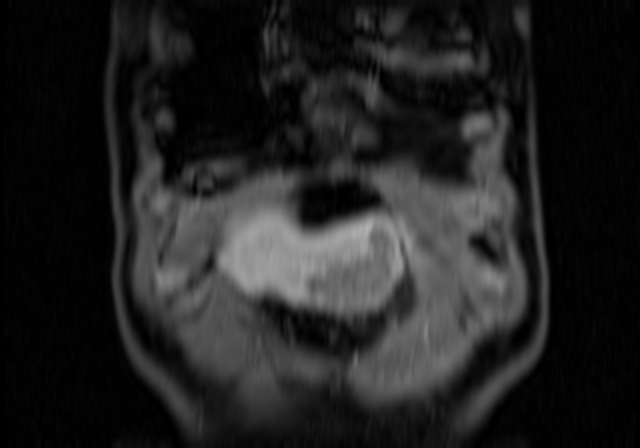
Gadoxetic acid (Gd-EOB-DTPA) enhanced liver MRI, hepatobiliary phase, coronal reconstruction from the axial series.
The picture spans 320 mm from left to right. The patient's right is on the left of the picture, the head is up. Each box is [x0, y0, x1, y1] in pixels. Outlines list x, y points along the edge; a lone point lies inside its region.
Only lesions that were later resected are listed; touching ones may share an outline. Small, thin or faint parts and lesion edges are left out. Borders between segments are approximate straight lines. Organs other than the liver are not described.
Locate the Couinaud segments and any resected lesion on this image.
Couinaud segment III lies at outline 259,196 272,196 269,208 294,230 361,217 396,224 405,271 391,299 376,314 313,314 227,279 214,264 224,218. The lesion occupies outline 373,224 397,225 391,246 393,292 382,307 373,307 370,314 333,314 330,307 303,307 294,299 302,292 304,274 314,273 318,260 322,264 323,252 364,252 366,232, located in Couinaud segment III, 63 mm across on this slice, darker than the surrounding parenchyma.